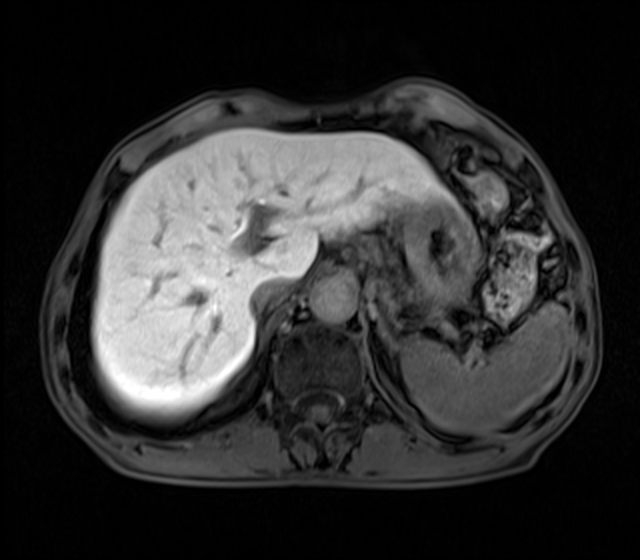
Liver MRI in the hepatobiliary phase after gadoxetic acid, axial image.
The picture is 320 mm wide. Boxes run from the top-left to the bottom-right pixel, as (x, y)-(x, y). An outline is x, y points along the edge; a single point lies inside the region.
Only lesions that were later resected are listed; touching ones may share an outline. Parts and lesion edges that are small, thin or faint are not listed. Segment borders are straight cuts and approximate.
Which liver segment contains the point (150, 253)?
Segment VIII (right anterior section, superior).
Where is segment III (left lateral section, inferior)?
Outline (248, 130) (379, 132) (393, 136) (427, 158) (457, 203) (422, 201) (398, 205) (369, 227) (335, 239) (300, 231) (268, 241).
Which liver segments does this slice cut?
Segments I, III, IV, VII and VIII.
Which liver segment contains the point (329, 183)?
Segment III (left lateral section, inferior).
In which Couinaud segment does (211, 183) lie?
Segment IV (left medial section).